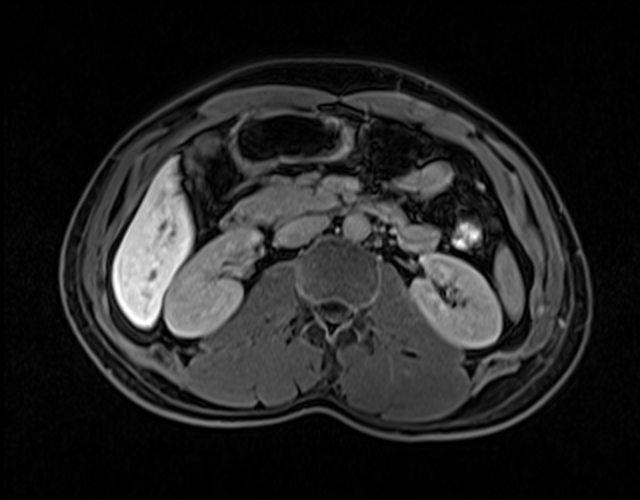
Gd-EOB-DTPA MRI, hepatobiliary phase, before liver resection, axial slice.
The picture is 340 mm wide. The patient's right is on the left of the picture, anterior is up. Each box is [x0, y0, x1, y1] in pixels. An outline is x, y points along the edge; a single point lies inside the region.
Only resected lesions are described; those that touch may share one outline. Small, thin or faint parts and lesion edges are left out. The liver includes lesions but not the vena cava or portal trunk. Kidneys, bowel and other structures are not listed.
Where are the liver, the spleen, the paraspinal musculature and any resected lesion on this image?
The liver occupies outline 170,160 175,162 177,193 185,202 191,226 189,249 161,296 155,319 149,325 138,325 118,301 114,260 154,176. Spleen: outline 500,248 509,250 509,253 515,258 519,270 519,279 521,280 521,315 519,317 512,317 508,313 506,304 500,297 498,280 496,279 496,260. The right paraspinal musculature is seen at outline 262,338 279,338 279,345 284,348 291,348 300,340 313,348 317,352 315,383 307,391 298,391 281,403 266,405 263,401 224,403 210,399 194,391 180,377 198,354 225,352. The left paraspinal musculature is seen at outline 354,346 361,346 368,358 376,355 378,346 383,346 410,360 425,358 457,364 467,374 467,397 457,407 425,419 386,419 381,411 358,409 344,391 346,364 342,361.
No resected lesion lies on this slice.